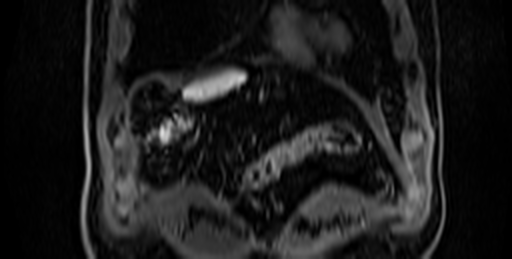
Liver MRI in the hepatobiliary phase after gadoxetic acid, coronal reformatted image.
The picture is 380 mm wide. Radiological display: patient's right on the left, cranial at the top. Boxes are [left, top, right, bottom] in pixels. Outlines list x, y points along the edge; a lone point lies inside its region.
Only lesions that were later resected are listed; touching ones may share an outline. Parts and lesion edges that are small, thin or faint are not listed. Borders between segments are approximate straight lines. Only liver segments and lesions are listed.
S2 lies at outline 226,69 237,69 239,73 245,75 242,80 208,80 209,77 216,77 219,73 224,73. S3: outline 193,81 241,81 241,83 233,84 226,92 219,92 216,96 209,96 206,100 189,100 184,95 184,90.
This slice passes through no resected lesion.